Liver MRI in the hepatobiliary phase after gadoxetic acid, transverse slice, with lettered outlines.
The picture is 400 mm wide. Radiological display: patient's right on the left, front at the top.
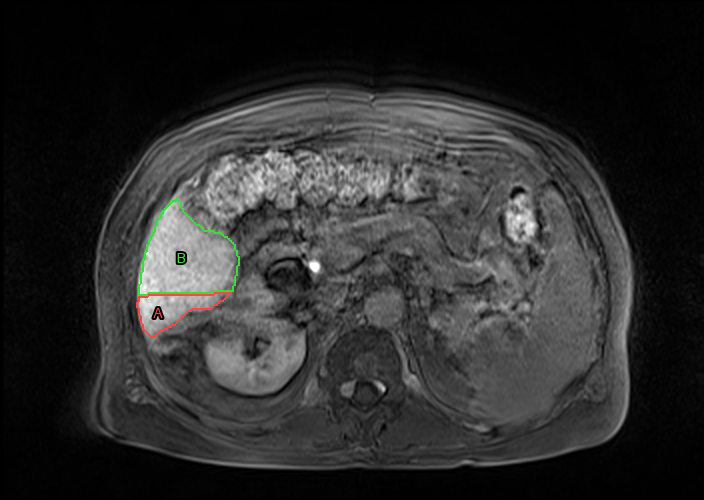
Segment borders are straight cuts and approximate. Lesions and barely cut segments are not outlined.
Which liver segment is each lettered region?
A: segment VI (right posterior section, inferior)
B: segment V (right anterior section, inferior)